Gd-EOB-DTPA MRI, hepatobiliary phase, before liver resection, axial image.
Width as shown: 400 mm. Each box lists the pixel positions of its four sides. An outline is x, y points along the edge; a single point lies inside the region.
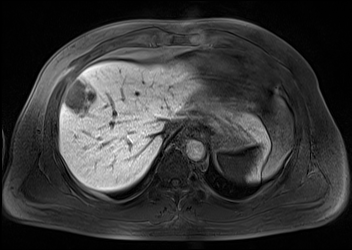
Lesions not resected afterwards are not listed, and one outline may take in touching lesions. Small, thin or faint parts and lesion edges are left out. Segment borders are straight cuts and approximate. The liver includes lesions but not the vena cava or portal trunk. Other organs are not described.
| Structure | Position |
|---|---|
| liver | left=59, top=62, right=201, bottom=189 and left=209, top=107, right=268, bottom=141 |
| spleen | outline (251, 149) (258, 149) (260, 151) (250, 169) (245, 171) (240, 176) (234, 176) (233, 174) (228, 173) (218, 157) (219, 155) (230, 155) (242, 158) |
| liver lesion | left=64, top=79, right=95, bottom=113; in Couinaud segment VIII; longest diameter 41 mm here; darker than the surrounding parenchyma |